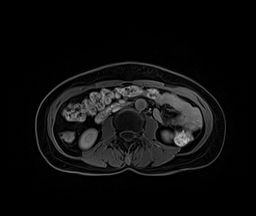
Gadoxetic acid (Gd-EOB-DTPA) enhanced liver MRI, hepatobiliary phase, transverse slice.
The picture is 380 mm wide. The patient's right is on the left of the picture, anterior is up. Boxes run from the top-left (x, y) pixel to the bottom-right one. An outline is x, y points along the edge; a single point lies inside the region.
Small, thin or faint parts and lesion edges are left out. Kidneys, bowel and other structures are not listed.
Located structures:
- Right paraspinal muscle group (erector spinae): (81, 144) to (123, 167)
- Left paraspinal muscle group (erector spinae): (133, 144) to (173, 167)